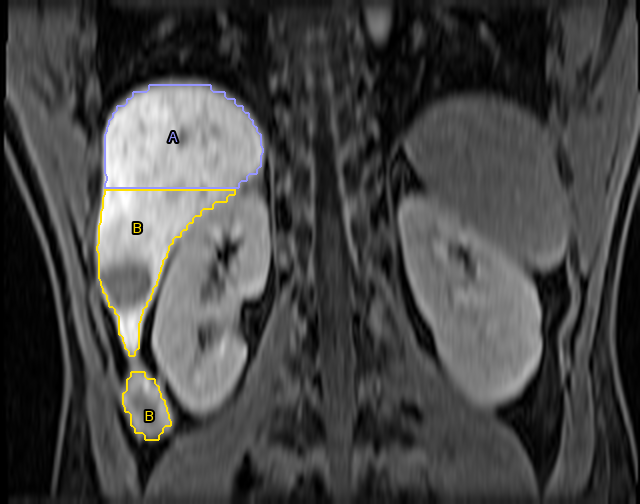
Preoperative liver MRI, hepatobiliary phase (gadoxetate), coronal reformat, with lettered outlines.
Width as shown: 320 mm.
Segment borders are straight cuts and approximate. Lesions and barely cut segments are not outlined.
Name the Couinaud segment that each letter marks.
A: segment VII (right posterior section, superior)
B: segment VI (right posterior section, inferior)